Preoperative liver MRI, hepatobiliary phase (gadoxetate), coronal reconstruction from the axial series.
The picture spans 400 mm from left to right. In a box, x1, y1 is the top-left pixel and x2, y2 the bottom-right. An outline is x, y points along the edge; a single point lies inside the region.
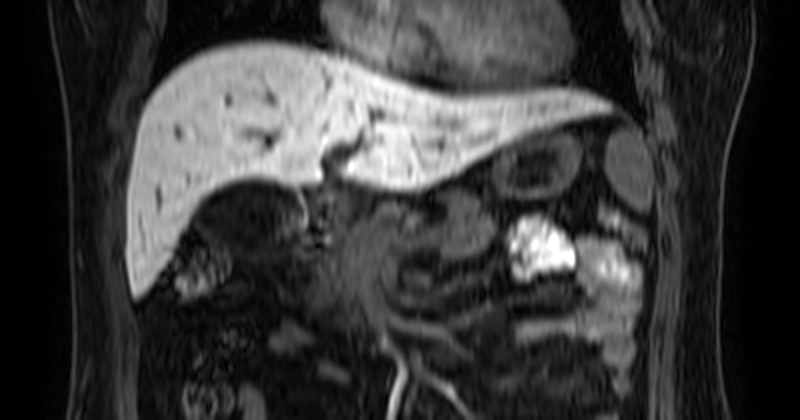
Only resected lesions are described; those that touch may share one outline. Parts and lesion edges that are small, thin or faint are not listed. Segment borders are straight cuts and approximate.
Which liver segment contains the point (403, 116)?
Couinaud segment II.
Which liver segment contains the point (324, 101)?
Couinaud segment IV.
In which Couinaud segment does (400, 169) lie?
Couinaud segment III.
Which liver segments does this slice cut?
Couinaud segments II, III, IV, V and VIII.